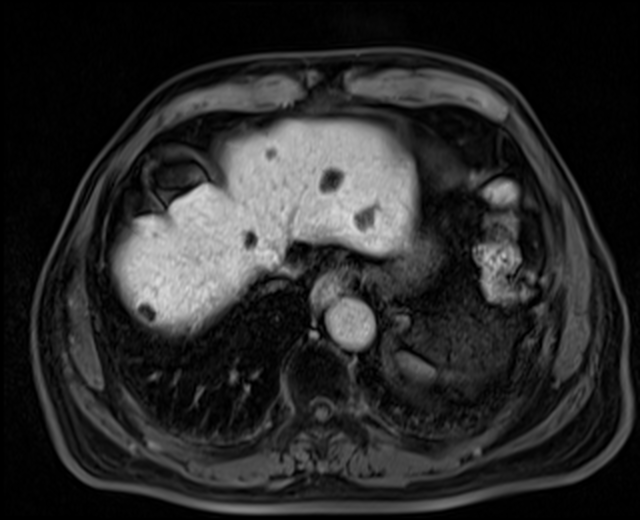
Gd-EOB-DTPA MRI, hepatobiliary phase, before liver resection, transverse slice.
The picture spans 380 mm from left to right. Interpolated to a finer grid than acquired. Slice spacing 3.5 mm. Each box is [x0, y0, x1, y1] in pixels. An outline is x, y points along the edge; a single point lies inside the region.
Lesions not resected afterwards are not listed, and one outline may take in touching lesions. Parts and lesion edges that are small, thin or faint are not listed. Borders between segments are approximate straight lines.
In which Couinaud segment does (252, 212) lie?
S4.
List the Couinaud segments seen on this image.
S2, S4, S7 and S8.
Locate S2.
Outline 306,118 364,124 373,122 391,130 401,140 417,180 417,223 403,249 389,255 370,255 367,251 358,251 341,243 304,243 290,237 298,199 298,178 302,177 304,163.
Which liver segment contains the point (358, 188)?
S2.
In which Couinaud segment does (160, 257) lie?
S8.